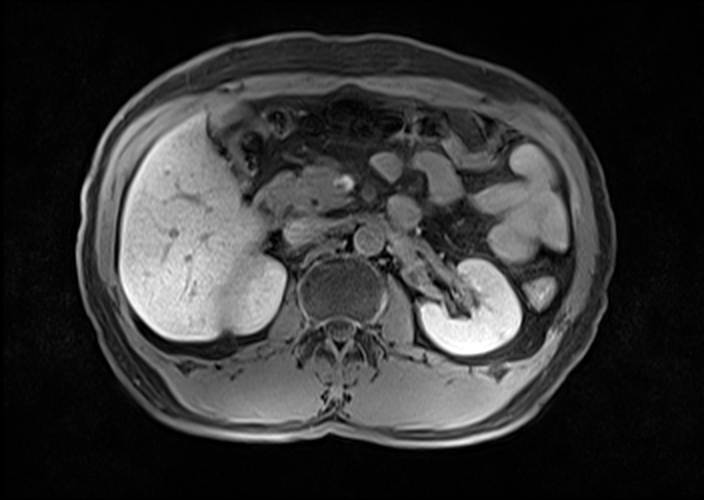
Hepatobiliary-phase MRI of the liver with Gd-EOB-DTPA, axial image.
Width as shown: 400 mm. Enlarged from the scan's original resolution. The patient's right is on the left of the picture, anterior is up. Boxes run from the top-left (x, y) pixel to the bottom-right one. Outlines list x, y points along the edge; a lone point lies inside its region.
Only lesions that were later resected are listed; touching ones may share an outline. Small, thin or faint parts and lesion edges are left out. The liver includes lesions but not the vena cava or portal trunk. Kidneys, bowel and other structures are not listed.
{"liver": "outline 198,112 205,112 205,139 235,182 241,205 255,220 257,235 217,288 219,327 215,335 207,339 174,339 148,325 126,295 120,277 122,222 132,182 150,150 160,138", "right paraspinal muscle group": "outline 286,348 299,348 295,358 298,366 310,358 321,358 329,366 319,394 321,403 307,415 226,413 196,401 182,389 180,378 192,366 231,374 246,362", "left paraspinal muscle group": "outline 388,356 432,370 491,378 499,384 499,397 477,415 447,423 368,423 350,417 344,409 348,399 344,374 348,366 354,362 375,366 380,358"}
No resected lesion lies on this slice.